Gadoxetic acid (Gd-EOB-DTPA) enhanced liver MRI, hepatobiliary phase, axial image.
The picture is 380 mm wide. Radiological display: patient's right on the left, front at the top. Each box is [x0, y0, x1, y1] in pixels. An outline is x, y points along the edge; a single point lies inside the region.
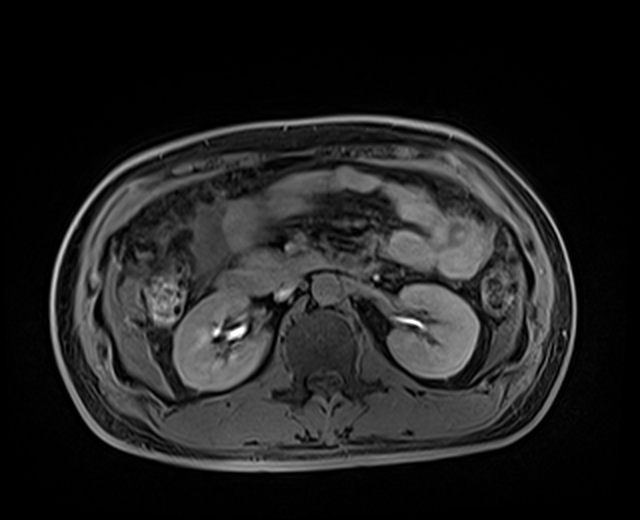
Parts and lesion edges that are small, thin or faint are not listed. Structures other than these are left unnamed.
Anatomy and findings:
- Right paraspinal musculature: [160, 400, 321, 449]
- Left paraspinal musculature: [336, 392, 495, 439]